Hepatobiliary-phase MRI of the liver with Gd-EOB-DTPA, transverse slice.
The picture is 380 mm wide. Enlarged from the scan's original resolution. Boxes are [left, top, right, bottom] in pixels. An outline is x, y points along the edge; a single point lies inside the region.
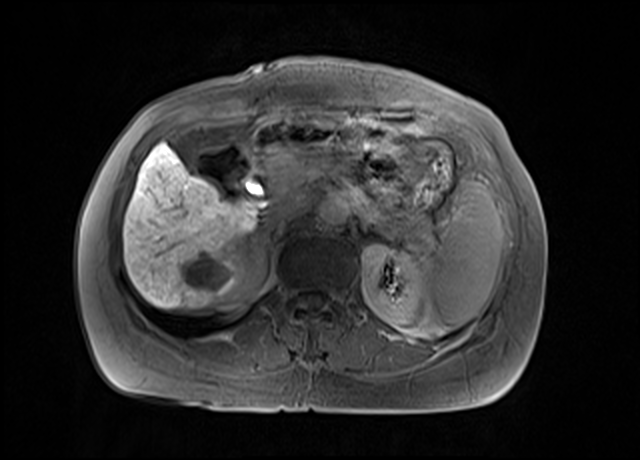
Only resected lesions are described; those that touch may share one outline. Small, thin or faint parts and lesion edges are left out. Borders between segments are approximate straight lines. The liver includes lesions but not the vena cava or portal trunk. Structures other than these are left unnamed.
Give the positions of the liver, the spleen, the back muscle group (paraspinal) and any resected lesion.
The liver lies at [124, 144, 253, 307]. The spleen lies at [430, 180, 501, 325]. The right back muscle group (paraspinal) is seen at [192, 326, 301, 369]. The left back muscle group (paraspinal) lies at [320, 324, 431, 373]. The liver lesion is seen at [178, 250, 233, 293], located in segment VI, 34 mm across on this slice, darker than the surrounding parenchyma.